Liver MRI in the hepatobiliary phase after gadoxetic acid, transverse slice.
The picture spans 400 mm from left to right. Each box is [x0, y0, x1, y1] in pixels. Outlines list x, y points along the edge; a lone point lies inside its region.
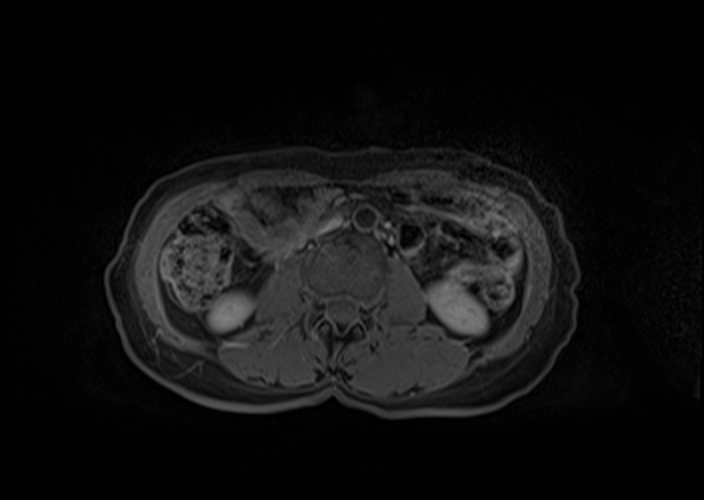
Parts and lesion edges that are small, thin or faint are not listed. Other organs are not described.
The right paraspinal musculature is seen at outline 296,328 301,330 304,340 315,336 327,352 323,365 313,372 311,379 282,383 277,379 266,381 261,377 244,377 218,357 222,342 279,338. The left paraspinal musculature lies at outline 392,334 420,344 465,348 469,352 469,361 457,375 439,385 414,385 391,395 358,389 352,383 354,376 346,361 348,348 361,344 377,352 380,342 384,338 389,340.